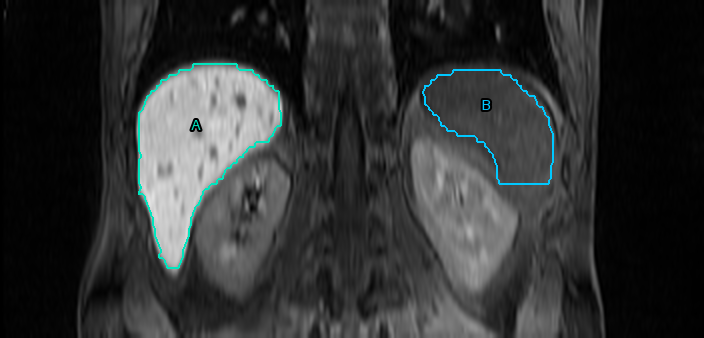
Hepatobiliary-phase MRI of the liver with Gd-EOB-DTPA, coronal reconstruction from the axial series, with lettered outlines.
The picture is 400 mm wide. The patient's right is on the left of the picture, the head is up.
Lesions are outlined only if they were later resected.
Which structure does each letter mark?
A: liver
B: spleen